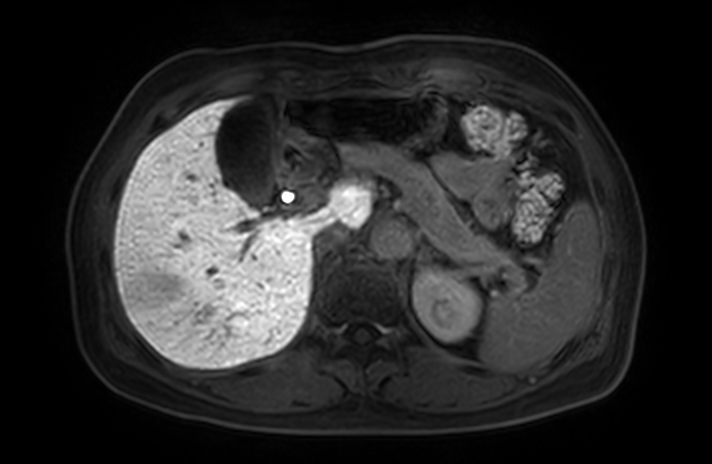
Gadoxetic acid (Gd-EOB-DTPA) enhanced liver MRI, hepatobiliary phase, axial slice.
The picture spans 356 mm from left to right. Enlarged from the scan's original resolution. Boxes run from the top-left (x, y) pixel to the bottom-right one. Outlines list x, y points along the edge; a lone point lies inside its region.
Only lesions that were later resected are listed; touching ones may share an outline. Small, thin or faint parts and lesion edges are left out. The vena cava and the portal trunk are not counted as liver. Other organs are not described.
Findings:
- Liver: outline 216,102 229,104 215,130 221,183 255,212 258,222 309,218 342,184 365,186 371,209 359,227 334,221 311,236 305,313 283,347 227,367 192,367 160,353 132,323 118,283 114,236 120,202 140,154 192,112
- Spleen: outline 580,202 591,208 595,218 599,260 595,291 583,317 555,351 535,363 511,369 488,363 482,357 482,332 490,302 529,294 548,275 560,224
- Hepatic lesion 1: (126, 268) to (193, 309); 34 mm across on this slice; hypointense relative to the liver
- Hepatic lesion 2: (194, 302) to (215, 325); 14 mm across on this slice; hypointense relative to the liver